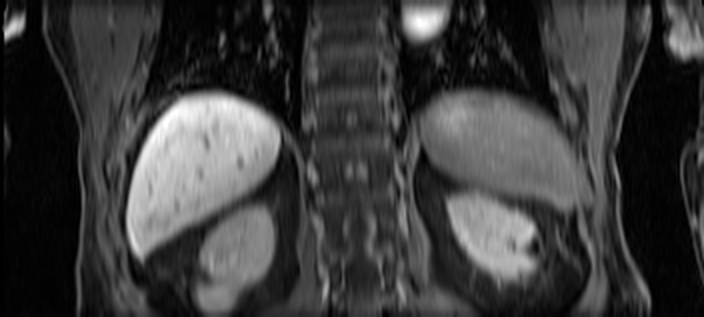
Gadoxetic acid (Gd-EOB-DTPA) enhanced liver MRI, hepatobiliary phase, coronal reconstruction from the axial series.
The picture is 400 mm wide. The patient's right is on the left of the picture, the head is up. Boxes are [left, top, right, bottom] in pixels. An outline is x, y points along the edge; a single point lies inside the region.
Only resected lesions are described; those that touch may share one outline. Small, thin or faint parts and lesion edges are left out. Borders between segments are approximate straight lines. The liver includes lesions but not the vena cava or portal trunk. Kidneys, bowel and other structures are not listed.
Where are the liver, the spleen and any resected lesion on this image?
The liver is seen at [126, 95, 279, 258]. Spleen: [420, 95, 569, 200].
No lesion that was later resected is cut by this slice.